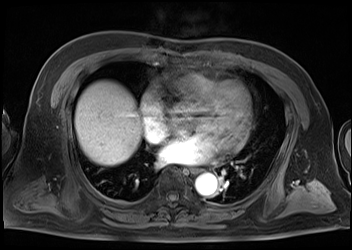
Hepatobiliary-phase MRI of the liver with Gd-EOB-DTPA, axial image.
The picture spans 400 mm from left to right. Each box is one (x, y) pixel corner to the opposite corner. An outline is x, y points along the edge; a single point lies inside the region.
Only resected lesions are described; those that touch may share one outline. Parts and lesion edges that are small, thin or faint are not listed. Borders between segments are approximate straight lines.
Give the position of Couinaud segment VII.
Outline 128,152 132,152 125,159 124,159 119,162 117,162 116,163 102,163 101,162 99,162 98,161 95,160 93,158 91,157 93,156 109,155 110,154 118,154 119,153 127,153.
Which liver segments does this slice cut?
Couinaud segments IV, VII and VIII.
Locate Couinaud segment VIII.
Outline 85,90 94,93 136,116 135,117 139,122 140,129 139,139 133,151 90,156 84,150 76,135 75,109 80,96.
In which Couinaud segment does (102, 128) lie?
Couinaud segment VIII.
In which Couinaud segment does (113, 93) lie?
Couinaud segment IV.